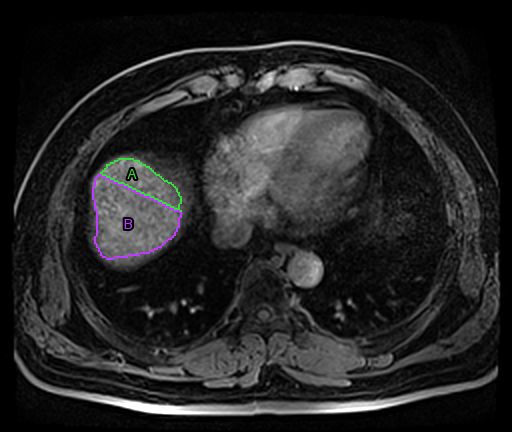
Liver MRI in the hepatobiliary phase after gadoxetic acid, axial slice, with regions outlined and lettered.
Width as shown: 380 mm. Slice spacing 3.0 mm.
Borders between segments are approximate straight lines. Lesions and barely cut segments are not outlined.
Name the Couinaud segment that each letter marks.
A: segment 4
B: segment 8